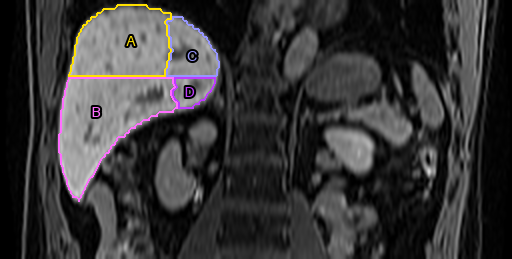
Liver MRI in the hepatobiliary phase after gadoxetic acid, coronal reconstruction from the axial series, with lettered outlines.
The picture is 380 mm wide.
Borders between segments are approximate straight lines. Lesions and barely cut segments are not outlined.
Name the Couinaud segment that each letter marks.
A: segment 8
B: segment 5
C: segment 7
D: segment 6